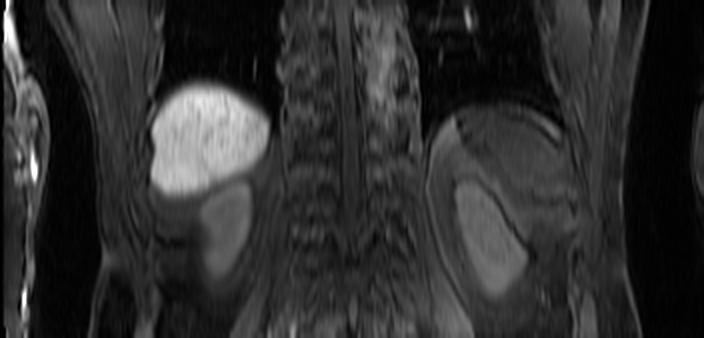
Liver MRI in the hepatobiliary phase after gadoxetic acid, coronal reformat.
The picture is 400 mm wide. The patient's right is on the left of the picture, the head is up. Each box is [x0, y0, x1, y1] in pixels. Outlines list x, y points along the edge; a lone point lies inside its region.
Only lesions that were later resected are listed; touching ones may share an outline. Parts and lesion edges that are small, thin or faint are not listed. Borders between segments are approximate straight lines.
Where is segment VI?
Outline 154,132 267,132 267,135 259,157 248,168 229,173 226,179 216,179 204,189 195,189 193,194 166,194 152,178 156,151.
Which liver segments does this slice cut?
Segments VI and VII.
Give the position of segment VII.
Outline 192,85 213,85 215,90 228,90 245,106 252,106 265,117 267,131 154,131 154,122 168,101 181,90 190,90.
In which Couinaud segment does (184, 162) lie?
Segment VI.